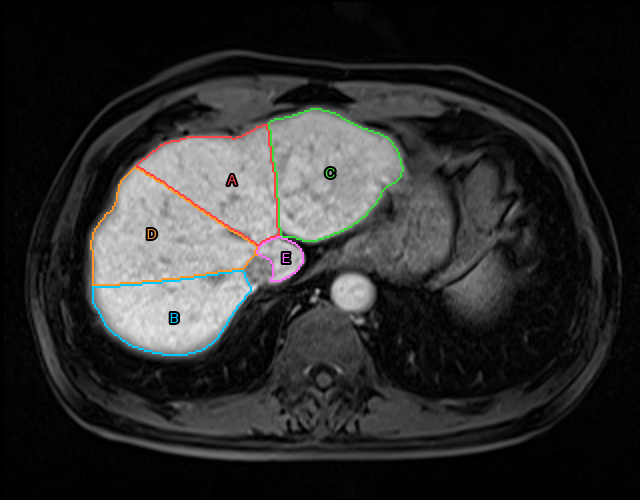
Gd-EOB-DTPA MRI, hepatobiliary phase, before liver resection, transverse slice, with lettered outlines.
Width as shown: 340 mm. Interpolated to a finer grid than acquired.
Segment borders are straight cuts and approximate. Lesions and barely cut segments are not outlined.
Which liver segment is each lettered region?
A: S4
B: S7
C: S2
D: S8
E: S1